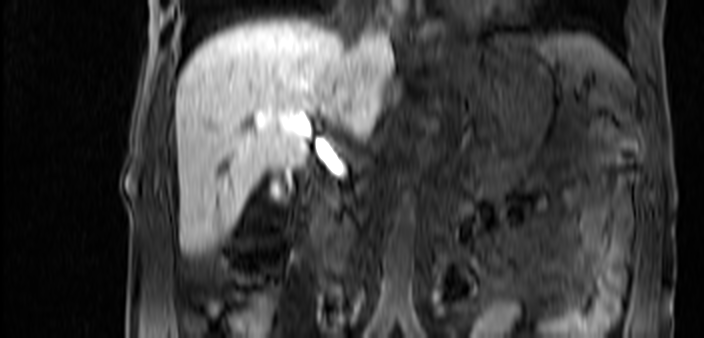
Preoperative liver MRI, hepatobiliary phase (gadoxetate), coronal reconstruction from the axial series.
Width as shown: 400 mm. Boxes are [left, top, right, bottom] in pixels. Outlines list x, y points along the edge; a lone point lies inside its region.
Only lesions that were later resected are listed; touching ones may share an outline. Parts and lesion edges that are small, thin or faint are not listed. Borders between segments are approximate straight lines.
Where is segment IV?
Outline 343,47 345,48 345,51 349,53 351,59 351,72 347,75 345,83 341,85 341,88 337,91 332,99 340,77 338,54 340,48.
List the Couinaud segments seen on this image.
Segments I, IV, V and VIII.
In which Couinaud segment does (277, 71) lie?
Segment VIII.
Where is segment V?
[178, 127, 307, 252].
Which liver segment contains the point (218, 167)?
Segment V.